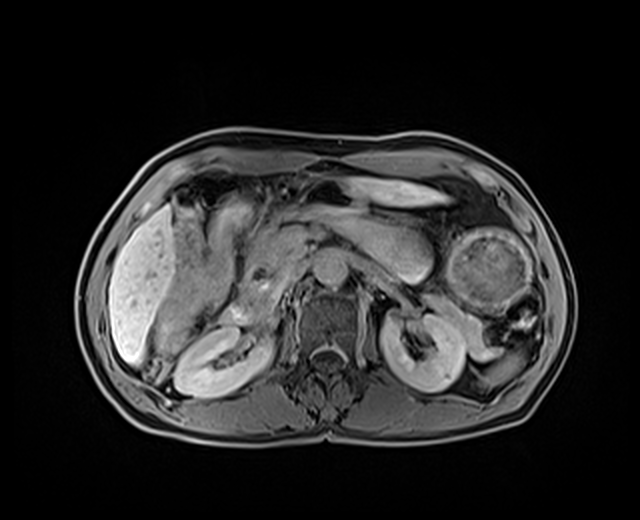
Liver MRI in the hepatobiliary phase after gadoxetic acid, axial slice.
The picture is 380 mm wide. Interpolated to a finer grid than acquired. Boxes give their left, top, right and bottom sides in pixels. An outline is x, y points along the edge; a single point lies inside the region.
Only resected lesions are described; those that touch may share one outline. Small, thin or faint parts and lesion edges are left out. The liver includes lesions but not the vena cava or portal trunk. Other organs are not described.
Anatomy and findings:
- Liver: outline (164, 204) (171, 206) (171, 249) (175, 256) (175, 271) (159, 300) (159, 313) (147, 332) (143, 361) (139, 367) (132, 367) (118, 353) (112, 337) (108, 288) (120, 250) and outline (344, 178) (395, 178) (412, 184) (427, 184) (451, 196) (453, 203) (417, 207) (380, 205) (366, 199)
- Right paraspinal musculature: outline (272, 384) (277, 384) (288, 398) (303, 394) (310, 386) (321, 390) (323, 407) (309, 414) (313, 420) (309, 429) (298, 431) (293, 425) (265, 431) (214, 429) (188, 423) (180, 415) (184, 402) (239, 402)
- Left paraspinal musculature: outline (370, 386) (389, 388) (424, 406) (477, 406) (479, 417) (457, 425) (395, 431) (344, 425) (348, 414) (336, 409) (334, 390) (347, 388) (355, 394) (355, 403) (361, 404)
No lesion that was later resected is cut by this slice.